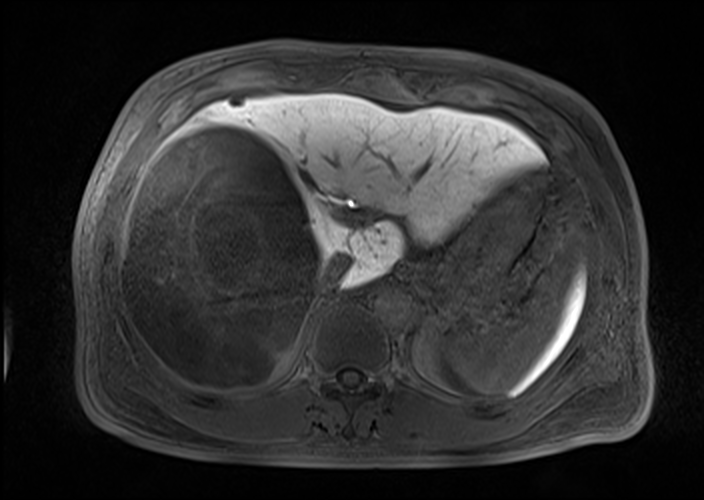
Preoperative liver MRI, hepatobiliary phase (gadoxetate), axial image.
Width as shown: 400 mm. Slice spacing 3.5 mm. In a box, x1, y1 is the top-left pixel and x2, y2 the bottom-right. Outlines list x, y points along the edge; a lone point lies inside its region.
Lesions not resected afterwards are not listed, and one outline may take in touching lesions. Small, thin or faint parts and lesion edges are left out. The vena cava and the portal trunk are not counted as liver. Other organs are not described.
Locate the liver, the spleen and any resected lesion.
Liver: outline 272,94 489,114 523,130 545,161 502,179 435,245 420,245 408,216 381,203 316,197 348,228 393,220 401,259 338,289 352,256 332,251 279,381 208,393 166,375 122,317 124,222 146,164 188,118 220,98 and outline 582,266 585,266 585,305 573,335 561,348 555,361 552,361 523,393 506,397 506,390 511,390 516,382 530,371 534,360 546,349 548,340 552,339 560,321 562,304 570,289 568,284 574,279 574,272. Spleen: outline 552,284 559,292 557,325 511,385 480,389 458,377 454,366 448,363 448,342 455,340 458,334 497,338 498,334 521,330 532,321 538,298. Liver lesion: outline 210,124 253,130 283,152 301,182 313,227 325,250 321,287 299,334 293,359 279,381 265,391 202,389 178,379 146,351 118,291 128,216 146,174 156,156 182,132, measuring 156 mm on this slice, hypointense to the surrounding liver.